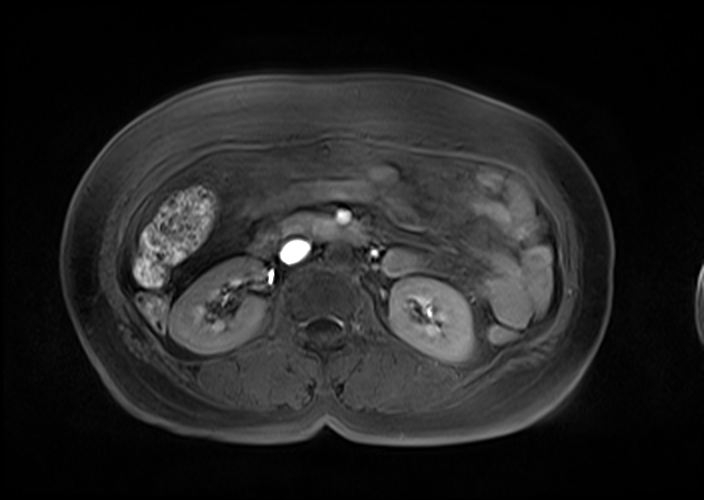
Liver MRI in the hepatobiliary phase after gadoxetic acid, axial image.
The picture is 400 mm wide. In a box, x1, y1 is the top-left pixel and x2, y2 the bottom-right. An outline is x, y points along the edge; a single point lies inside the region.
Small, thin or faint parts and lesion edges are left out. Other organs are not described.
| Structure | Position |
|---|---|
| right paraspinal musculature | x1=198 y1=348 x2=319 y2=409 |
| left paraspinal musculature | x1=332 y1=348 x2=461 y2=411 |